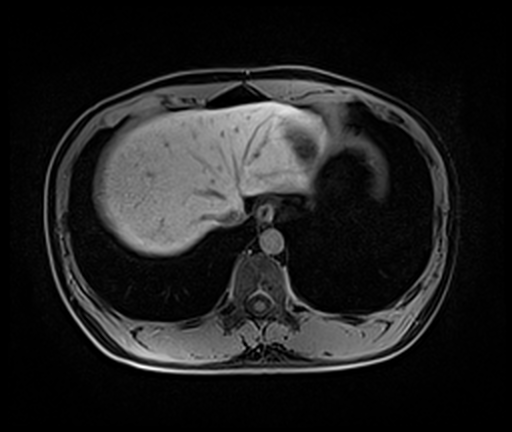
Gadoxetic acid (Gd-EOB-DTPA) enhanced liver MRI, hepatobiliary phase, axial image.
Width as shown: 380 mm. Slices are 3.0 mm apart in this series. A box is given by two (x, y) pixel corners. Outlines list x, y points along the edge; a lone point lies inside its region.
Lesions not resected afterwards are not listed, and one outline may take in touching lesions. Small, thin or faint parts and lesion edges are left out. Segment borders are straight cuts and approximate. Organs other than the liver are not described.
Segment II (left lateral section, superior) lies at outline (258, 102) (275, 102) (291, 106) (319, 118) (325, 130) (325, 139) (321, 145) (320, 134) (303, 121) (288, 119) (281, 126) (281, 135) (293, 146) (295, 155) (311, 170) (309, 181) (303, 189) (268, 189) (240, 197) (224, 108). Segment IV (left medial section) is seen at outline (184, 110) (225, 112) (239, 194) (231, 203) (181, 167) (146, 149) (128, 133) (158, 116). Segment VII (right posterior section, superior) occupies outline (146, 218) (215, 218) (215, 225) (185, 249) (173, 253) (150, 253) (128, 245) (110, 223) (114, 220). Segment VIII (right anterior section, superior): outline (124, 134) (129, 134) (146, 150) (199, 180) (206, 188) (223, 198) (229, 204) (229, 209) (217, 217) (146, 217) (110, 221) (100, 201) (102, 176) (112, 146).
No resected lesion lies on this slice.